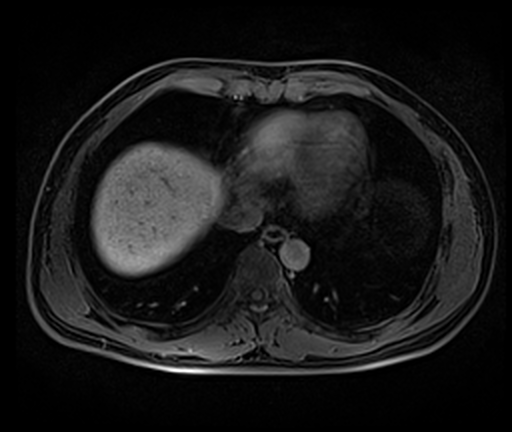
Preoperative liver MRI, hepatobiliary phase (gadoxetate), transverse slice.
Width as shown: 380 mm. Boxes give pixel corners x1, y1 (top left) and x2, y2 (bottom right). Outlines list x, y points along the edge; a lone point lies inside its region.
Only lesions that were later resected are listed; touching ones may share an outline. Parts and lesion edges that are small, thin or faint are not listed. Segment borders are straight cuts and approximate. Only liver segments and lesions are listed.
Segment IV: (177, 174). Segment VII lies at (134, 262). Segment VIII: (128, 217).
No lesion that was later resected is cut by this slice.